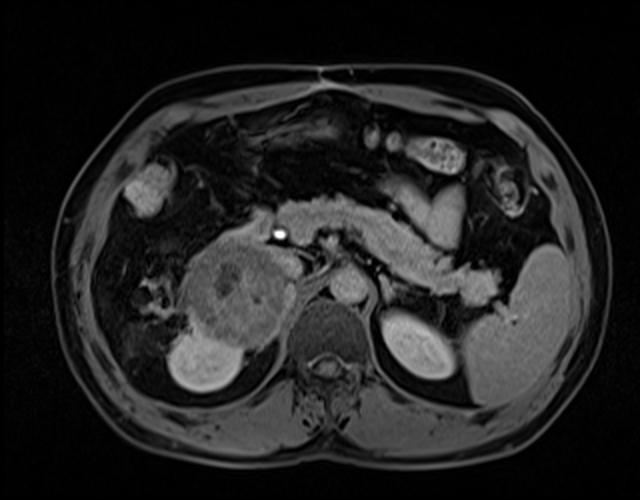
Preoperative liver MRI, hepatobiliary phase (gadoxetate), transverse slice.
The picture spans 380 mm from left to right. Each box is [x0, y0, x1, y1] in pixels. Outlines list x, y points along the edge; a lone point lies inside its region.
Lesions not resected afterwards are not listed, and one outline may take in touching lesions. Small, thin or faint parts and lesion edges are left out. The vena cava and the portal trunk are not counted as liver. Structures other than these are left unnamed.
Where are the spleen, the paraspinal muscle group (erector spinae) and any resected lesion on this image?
The spleen lies at outline 546,246 559,250 567,266 567,303 561,331 541,371 517,397 497,403 478,401 470,391 466,336 470,328 506,313 528,258 533,258 534,252. Right paraspinal muscle group (erector spinae): outline 282,384 293,386 294,410 302,398 315,398 321,404 321,415 307,432 307,441 287,447 280,443 273,451 252,451 204,445 190,437 190,428 200,424 243,418. The left paraspinal muscle group (erector spinae) occupies outline 374,386 381,386 396,404 405,404 424,416 431,414 440,422 483,428 485,435 431,455 364,447 344,431 350,418 332,415 332,404 338,396 351,396 357,402 364,388. The hepatic lesion is seen at outline 224,234 237,234 244,240 259,242 273,254 287,274 287,303 267,341 261,345 232,347 218,343 196,333 188,321 184,282 190,258, 70 mm across on this slice.